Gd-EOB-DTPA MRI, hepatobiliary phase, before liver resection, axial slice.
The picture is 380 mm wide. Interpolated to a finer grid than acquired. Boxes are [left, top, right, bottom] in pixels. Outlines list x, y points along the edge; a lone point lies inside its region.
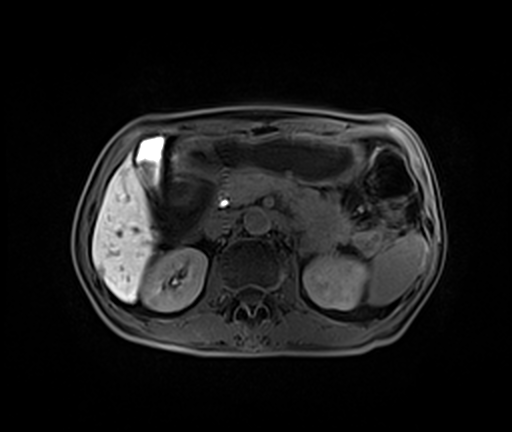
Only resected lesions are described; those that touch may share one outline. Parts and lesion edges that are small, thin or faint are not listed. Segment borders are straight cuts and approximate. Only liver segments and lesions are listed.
Segment V lies at [94, 154, 151, 251]. Segment VI occupies [94, 240, 149, 301].
This slice passes through no resected lesion.